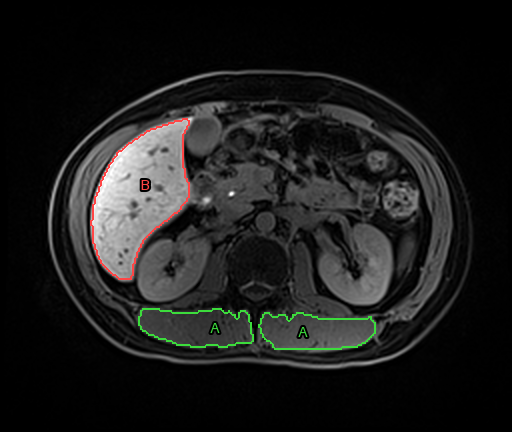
Preoperative liver MRI, hepatobiliary phase (gadoxetate), axial slice, with regions outlined and lettered.
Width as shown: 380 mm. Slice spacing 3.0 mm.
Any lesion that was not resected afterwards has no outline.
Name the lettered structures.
A: paraspinal muscle group (erector spinae)
B: liver